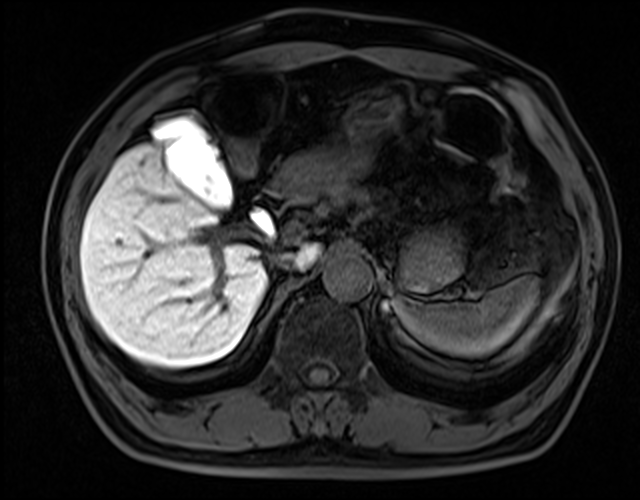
Gd-EOB-DTPA MRI, hepatobiliary phase, before liver resection, axial slice.
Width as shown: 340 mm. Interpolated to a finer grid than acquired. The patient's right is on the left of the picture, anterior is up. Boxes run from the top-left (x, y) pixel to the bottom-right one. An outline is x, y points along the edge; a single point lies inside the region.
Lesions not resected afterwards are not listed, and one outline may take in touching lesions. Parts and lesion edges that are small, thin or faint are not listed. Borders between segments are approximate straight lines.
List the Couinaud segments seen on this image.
Segments I, V and VI.
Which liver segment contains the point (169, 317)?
Segment VI.
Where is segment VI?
(82, 266) to (269, 367).